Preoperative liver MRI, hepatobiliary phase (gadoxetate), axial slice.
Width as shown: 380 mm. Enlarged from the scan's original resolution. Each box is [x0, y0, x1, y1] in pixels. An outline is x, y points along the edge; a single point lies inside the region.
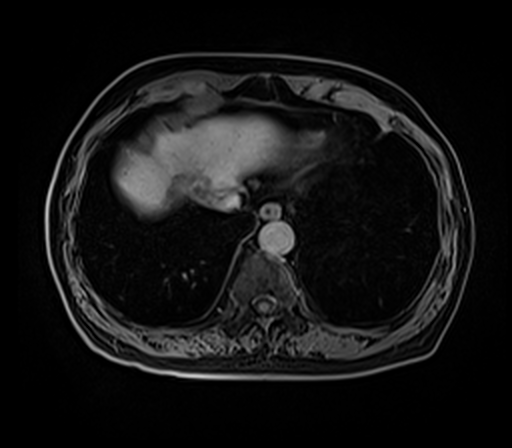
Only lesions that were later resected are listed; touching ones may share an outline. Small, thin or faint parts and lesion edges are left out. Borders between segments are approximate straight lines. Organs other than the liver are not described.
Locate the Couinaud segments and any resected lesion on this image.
Couinaud segment I occupies outline 228,194 237,194 237,197 239,198 239,205 236,205 235,207 226,207 224,205 224,198. Couinaud segment II: outline 230,118 267,120 277,128 281,138 279,151 273,161 240,175 233,185. Couinaud segment IV occupies outline 226,118 229,118 231,128 231,187 227,191 208,191 198,172 162,134 191,130 204,122. Couinaud segment VIII is seen at outline 158,136 163,136 197,172 209,192 207,195 184,197 179,203 170,203 165,207 153,209 138,209 124,195 114,175 122,152 147,152. The lesion is seen at [166, 172, 213, 203], lying in Couinaud segment VIII, measuring 37 mm on this slice, darker than the surrounding parenchyma.